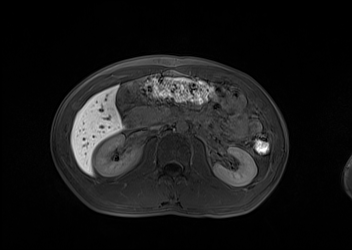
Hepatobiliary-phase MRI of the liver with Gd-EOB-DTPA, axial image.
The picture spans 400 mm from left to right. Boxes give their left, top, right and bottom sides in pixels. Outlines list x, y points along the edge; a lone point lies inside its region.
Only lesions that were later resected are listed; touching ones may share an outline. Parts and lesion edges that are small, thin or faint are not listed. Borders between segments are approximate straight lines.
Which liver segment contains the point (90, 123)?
Segment V (right anterior section, inferior).
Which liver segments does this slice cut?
Segments IV, V and VI.
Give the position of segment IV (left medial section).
Outline (116, 85) (119, 85) (115, 96) (115, 105) (119, 114) (118, 117) (87, 103) (87, 101) (95, 94).